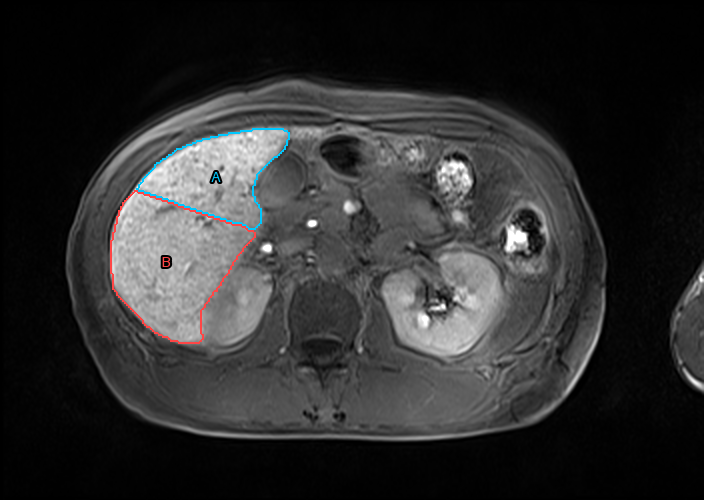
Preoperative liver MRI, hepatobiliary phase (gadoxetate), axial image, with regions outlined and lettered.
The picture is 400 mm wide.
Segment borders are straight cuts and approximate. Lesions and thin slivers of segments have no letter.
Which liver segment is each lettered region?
A: S5
B: S6